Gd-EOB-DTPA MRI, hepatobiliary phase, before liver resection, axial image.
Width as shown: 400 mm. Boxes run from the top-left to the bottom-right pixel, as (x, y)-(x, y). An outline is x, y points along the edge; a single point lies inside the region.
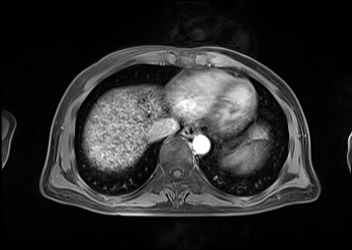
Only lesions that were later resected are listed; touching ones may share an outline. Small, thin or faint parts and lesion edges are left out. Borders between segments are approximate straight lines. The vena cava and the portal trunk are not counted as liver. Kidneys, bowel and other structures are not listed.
Liver: outline (130, 89) (149, 89) (153, 91) (159, 96) (159, 113) (151, 122) (144, 126) (145, 136) (143, 138) (145, 143) (138, 157) (122, 168) (105, 169) (95, 161) (90, 152) (86, 151) (86, 126) (91, 113) (99, 103) (101, 98) (111, 93). The spleen is seen at outline (244, 151) (250, 151) (251, 152) (250, 161) (248, 162) (246, 167) (243, 167) (242, 161) (236, 161) (235, 163) (234, 163) (234, 162) (231, 160) (232, 157) (233, 157) (235, 155) (238, 155) (239, 153).
No lesion that was later resected is cut by this slice.